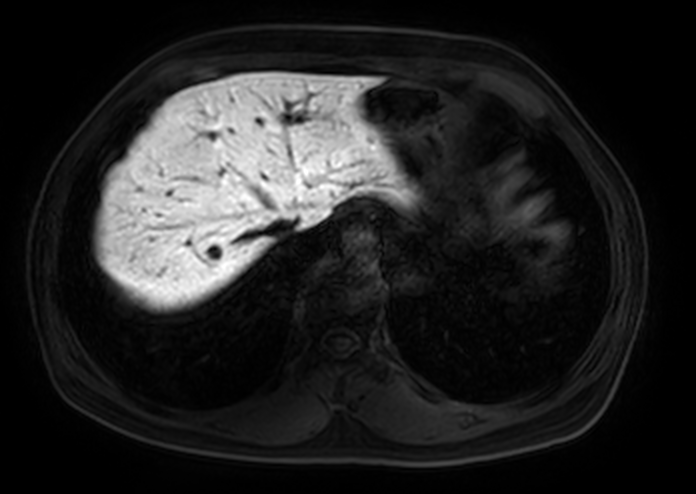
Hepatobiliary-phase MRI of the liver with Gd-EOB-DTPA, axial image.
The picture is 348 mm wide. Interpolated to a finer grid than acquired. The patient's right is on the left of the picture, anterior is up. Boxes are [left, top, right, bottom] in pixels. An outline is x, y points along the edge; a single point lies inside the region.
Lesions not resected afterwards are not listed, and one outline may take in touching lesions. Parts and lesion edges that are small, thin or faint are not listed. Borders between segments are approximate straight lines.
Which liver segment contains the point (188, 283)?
Segment VII.
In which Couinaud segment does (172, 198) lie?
Segment VIII.
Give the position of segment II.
Outline 238,74 379,76 383,81 359,98 359,109 391,144 409,183 415,186 411,213 400,211 379,195 362,195 345,203 334,203 331,209 308,207 297,214 295,223 284,221 230,77.
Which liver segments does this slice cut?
Segments I, II, IV, VII and VIII.